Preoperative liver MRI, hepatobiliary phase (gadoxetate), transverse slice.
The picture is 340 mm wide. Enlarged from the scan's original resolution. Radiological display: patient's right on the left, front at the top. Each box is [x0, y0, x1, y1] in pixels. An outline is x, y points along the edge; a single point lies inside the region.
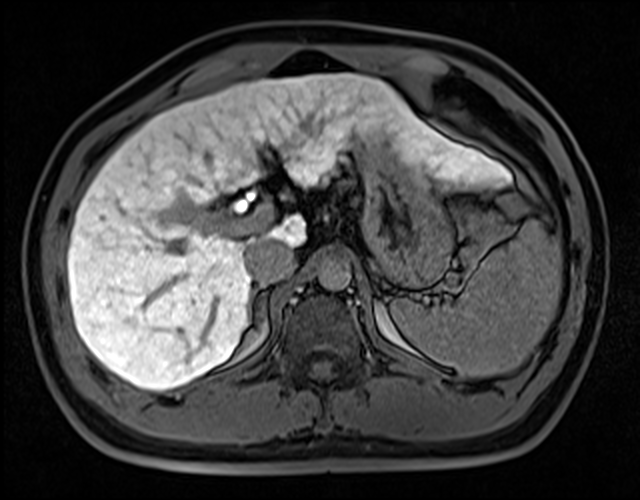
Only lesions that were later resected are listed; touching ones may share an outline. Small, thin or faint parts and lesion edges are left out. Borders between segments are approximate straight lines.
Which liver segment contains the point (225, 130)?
S4.
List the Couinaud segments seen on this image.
S1, S3, S4, S7 and S8.